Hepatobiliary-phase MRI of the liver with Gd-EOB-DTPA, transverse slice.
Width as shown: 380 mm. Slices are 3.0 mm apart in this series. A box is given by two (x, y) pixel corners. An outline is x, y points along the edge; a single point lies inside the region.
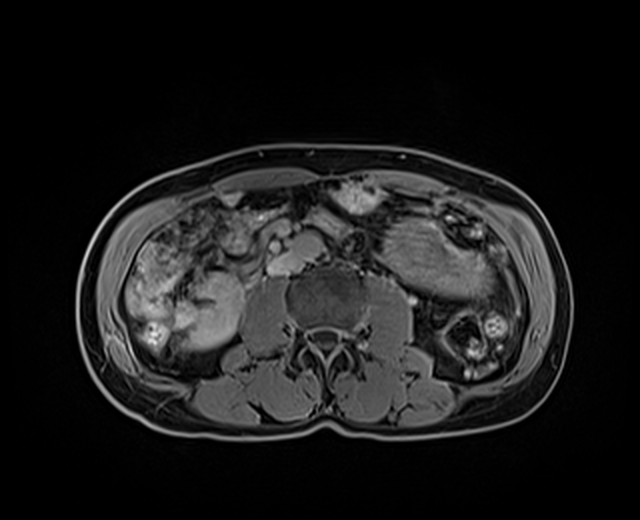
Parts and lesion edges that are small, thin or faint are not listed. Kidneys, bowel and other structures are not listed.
The right paraspinal musculature is seen at (196, 360)-(319, 423). The left paraspinal musculature lies at (334, 364)-(453, 427).